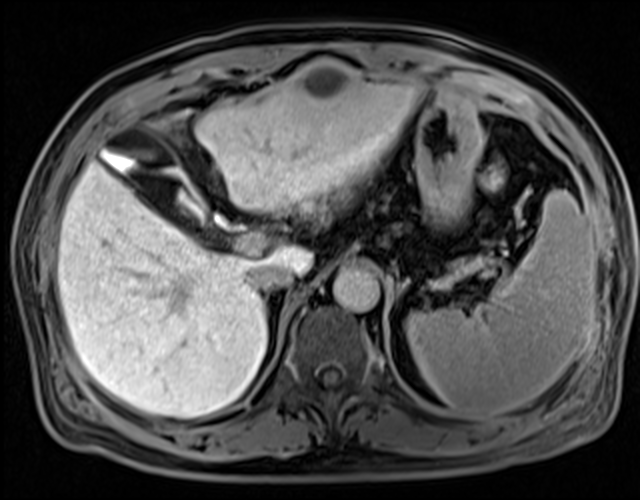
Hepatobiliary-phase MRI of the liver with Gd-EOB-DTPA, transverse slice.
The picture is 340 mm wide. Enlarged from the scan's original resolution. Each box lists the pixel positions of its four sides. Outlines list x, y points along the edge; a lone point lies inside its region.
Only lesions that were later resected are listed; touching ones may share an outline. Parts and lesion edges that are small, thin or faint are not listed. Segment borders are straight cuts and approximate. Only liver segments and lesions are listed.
{"segment I": "outline (286, 244) (299, 244) (300, 246) (305, 246) (315, 254) (313, 265) (305, 277) (298, 277) (291, 269) (286, 269) (279, 265) (268, 265) (267, 263) (264, 263) (264, 260) (272, 252) (275, 252) (278, 248) (281, 248)", "segment III": "outline (312, 56) (341, 58) (374, 82) (409, 84) (417, 90) (417, 101) (389, 151) (359, 179) (283, 211) (240, 211) (228, 199) (216, 162) (194, 139) (192, 120) (228, 98) (243, 100) (256, 90) (281, 82)", "segment V": "outline (90, 160) (123, 184) (142, 206) (204, 252) (247, 262) (243, 279) (60, 277) (60, 238) (66, 208)", "segment VI": "outline (60, 278) (243, 280) (257, 294) (265, 310) (265, 355) (247, 387) (217, 409) (189, 417) (142, 409) (100, 383) (82, 361) (68, 325)", "hepatic lesion": "outline (316, 66) (333, 66) (336, 70) (341, 70) (349, 78) (349, 83) (333, 99) (312, 97) (307, 91) (304, 91) (302, 76) (305, 76) (310, 68); located in segment III; longest diameter 26 mm here; hypointense to the surrounding liver"}